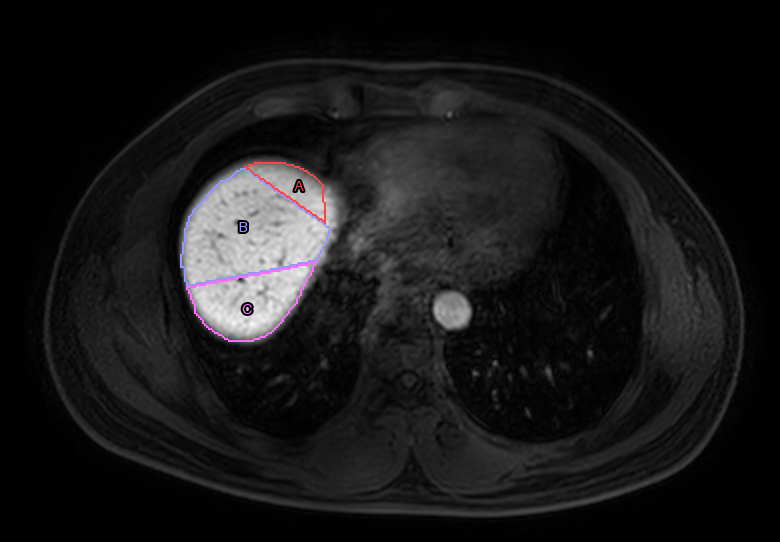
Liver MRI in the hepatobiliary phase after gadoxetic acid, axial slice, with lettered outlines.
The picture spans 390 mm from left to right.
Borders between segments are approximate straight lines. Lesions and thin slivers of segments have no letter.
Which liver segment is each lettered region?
A: segment IV
B: segment VIII
C: segment VII